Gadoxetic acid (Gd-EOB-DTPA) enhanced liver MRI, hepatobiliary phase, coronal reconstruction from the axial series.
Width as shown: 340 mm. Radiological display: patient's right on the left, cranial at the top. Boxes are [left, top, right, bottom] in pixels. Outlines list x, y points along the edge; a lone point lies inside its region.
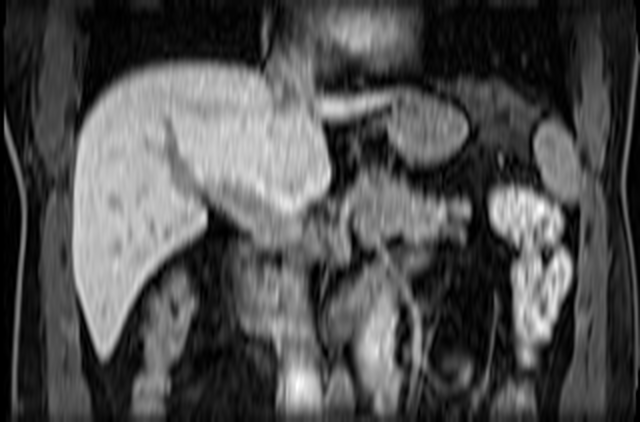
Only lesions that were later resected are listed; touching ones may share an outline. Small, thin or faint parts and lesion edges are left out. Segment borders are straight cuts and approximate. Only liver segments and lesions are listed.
{"segment I": "outline 295,105 304,105 313,119 319,119 327,146 329,183 322,197 313,197 310,203 303,203 300,210 275,210 272,203 258,196 254,179 266,163 278,126", "segment II": "[300, 92, 387, 118]", "segment IV": "outline 285,92 298,92 301,104 295,104 292,111 287,111 285,113 285,117 277,126 274,137 276,120 278,117 278,107 276,104 273,105 272,99 282,99", "segment V": "[72, 191, 207, 355]", "segment VIII": "[74, 59, 277, 190]"}
No resected lesion lies on this slice.